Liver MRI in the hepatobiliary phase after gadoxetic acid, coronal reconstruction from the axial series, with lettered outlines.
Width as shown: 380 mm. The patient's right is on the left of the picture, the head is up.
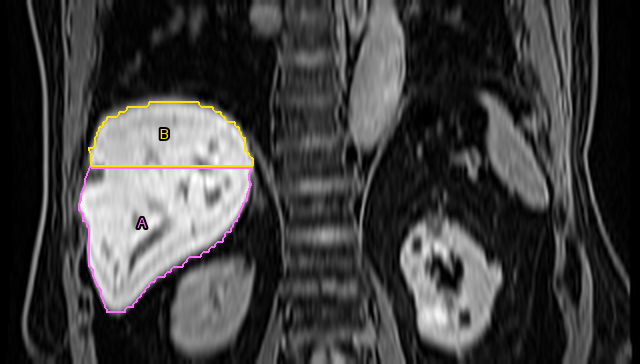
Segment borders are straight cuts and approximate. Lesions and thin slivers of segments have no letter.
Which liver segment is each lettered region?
A: segment 6
B: segment 7